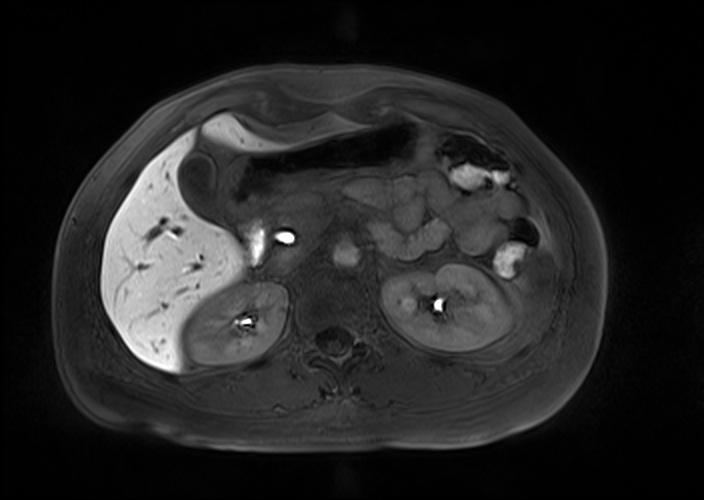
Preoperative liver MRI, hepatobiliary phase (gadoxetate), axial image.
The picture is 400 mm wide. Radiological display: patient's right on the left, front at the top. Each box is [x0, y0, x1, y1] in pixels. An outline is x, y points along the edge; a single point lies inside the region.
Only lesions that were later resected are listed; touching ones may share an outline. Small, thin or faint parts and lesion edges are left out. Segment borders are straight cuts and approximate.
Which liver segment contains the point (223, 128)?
Segment III (left lateral section, inferior).
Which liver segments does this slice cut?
Segments III, V and VI.
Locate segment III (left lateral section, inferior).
Outline 216,114 229,114 235,118 235,121 242,128 249,130 254,136 268,142 283,144 289,149 287,151 238,151 227,143 210,141 204,137 202,126 206,120.